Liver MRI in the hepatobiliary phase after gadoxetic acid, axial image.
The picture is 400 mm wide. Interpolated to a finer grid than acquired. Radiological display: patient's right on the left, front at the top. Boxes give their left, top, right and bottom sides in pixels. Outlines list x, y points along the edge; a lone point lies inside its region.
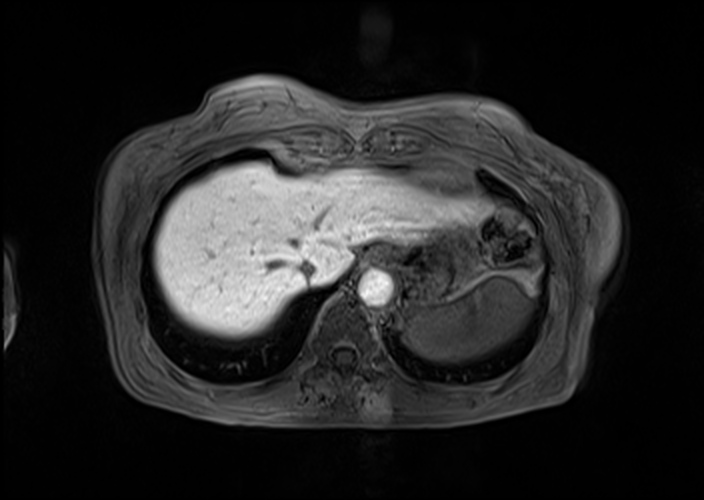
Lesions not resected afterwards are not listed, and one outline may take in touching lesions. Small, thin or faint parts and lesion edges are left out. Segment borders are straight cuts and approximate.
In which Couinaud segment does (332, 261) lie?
Segment 1.
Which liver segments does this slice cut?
Segments 1, 2, 4, 7 and 8.
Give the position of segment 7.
Outline (158, 268) (301, 268) (305, 285) (279, 308) (267, 325) (247, 333) (222, 333) (192, 323) (176, 309) (160, 281).